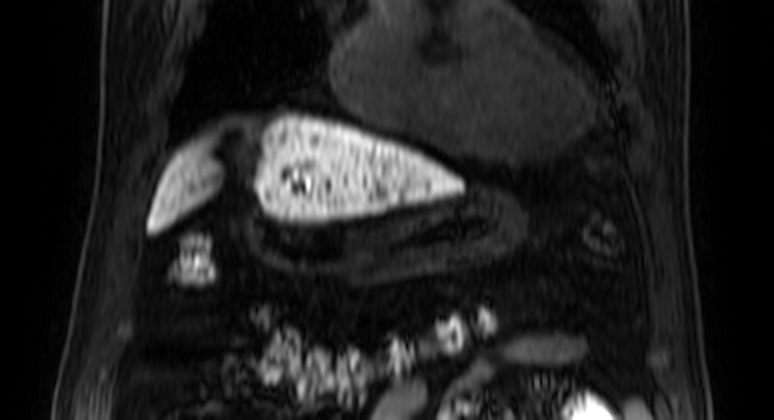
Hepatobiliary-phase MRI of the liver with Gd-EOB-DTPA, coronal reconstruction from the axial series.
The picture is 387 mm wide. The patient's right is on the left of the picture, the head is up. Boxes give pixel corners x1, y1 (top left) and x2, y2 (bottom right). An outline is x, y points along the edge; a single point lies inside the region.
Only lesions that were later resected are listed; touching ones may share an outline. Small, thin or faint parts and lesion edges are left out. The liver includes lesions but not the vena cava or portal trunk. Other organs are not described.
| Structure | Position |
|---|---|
| liver | outline 279,108 364,124 369,132 418,148 461,186 428,199 399,199 366,215 279,219 262,210 254,173 230,162 250,141 244,127 229,127 215,153 223,186 169,223 172,231 155,235 178,149 221,120 266,116 |